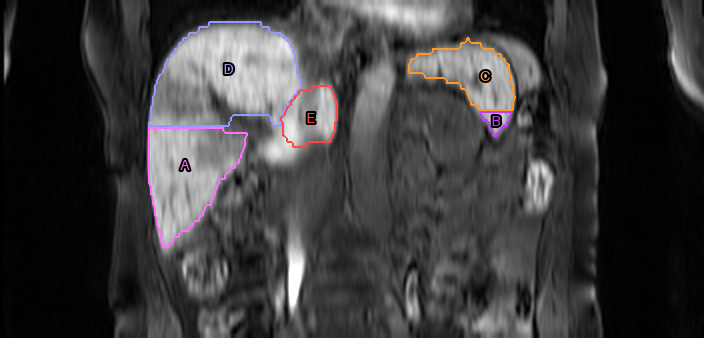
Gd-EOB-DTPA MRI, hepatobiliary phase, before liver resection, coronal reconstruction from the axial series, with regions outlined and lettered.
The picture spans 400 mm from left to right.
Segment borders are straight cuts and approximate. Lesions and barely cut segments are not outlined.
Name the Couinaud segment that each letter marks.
A: segment V (right anterior section, inferior)
B: segment III (left lateral section, inferior)
C: segment II (left lateral section, superior)
D: segment VIII (right anterior section, superior)
E: segment I (caudate lobe)